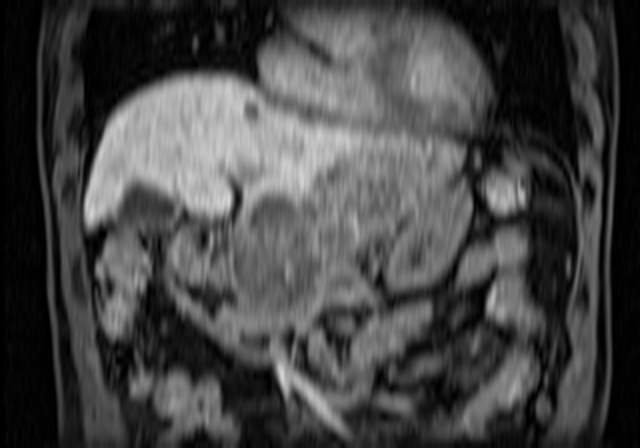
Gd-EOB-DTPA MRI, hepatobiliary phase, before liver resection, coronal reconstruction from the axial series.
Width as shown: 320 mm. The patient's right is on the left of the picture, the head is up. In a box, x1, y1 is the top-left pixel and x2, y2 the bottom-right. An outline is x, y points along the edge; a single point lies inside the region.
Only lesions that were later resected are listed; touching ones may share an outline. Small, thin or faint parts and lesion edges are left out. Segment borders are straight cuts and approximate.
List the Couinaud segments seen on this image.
Couinaud segments II, III, IV, V and VIII.
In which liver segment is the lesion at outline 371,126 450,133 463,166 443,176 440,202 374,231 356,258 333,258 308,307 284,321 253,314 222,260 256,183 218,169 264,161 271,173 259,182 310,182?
Couinaud segment III, extending into Couinaud segment II.
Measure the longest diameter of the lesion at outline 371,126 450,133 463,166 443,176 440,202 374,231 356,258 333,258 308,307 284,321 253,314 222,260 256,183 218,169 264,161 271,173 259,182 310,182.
About 135 mm.
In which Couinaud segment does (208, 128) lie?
Couinaud segment IV.
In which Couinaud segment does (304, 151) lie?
Couinaud segment II.
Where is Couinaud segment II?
Outline 278,112 302,112 321,126 428,126 431,133 450,133 459,141 465,148 465,166 457,169 457,180 449,182 246,181 270,152.
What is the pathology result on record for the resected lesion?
Hepatocellular carcinoma.